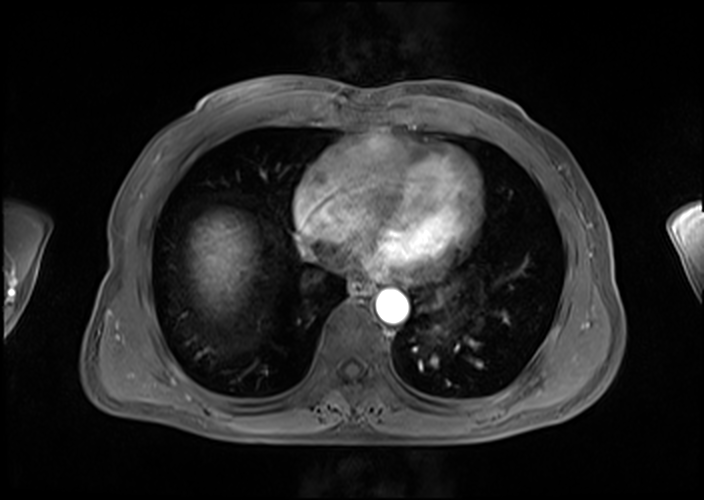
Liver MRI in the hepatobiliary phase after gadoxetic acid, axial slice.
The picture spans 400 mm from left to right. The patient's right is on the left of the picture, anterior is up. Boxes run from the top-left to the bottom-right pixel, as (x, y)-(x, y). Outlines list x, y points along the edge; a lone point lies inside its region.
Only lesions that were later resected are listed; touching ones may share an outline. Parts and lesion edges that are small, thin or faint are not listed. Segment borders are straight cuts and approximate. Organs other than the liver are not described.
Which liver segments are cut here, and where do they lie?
Segment VIII (right anterior section, superior) lies at (222, 250).
No resected lesion lies on this slice.